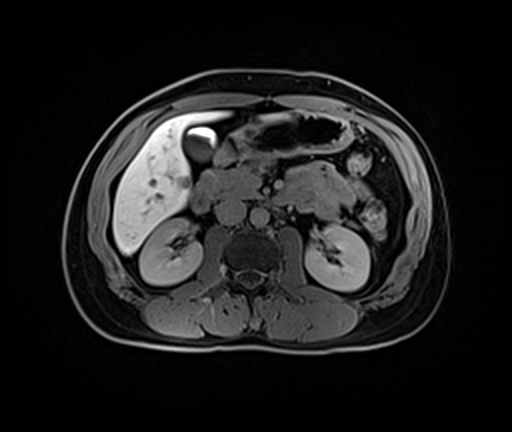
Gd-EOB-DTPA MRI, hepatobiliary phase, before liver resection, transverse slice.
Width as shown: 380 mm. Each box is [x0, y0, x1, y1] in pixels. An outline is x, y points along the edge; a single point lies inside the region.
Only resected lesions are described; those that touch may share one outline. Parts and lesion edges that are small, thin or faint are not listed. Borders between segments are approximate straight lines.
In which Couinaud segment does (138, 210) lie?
Segment VI.
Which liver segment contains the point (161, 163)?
Segment V.
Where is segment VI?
Outline 120,184 187,190 183,205 171,215 164,217 131,253 124,253 118,247 114,235 114,202.
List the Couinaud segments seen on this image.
Segments IV, V and VI.
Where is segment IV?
Outline 200,112 225,112 225,115 209,121 192,121 191,123 184,119 184,116 188,114 199,114.
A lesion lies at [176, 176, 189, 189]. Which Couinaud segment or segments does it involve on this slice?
Segment V.
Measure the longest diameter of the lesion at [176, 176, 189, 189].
About 12 mm.
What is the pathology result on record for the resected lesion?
Hepatocellular carcinoma.